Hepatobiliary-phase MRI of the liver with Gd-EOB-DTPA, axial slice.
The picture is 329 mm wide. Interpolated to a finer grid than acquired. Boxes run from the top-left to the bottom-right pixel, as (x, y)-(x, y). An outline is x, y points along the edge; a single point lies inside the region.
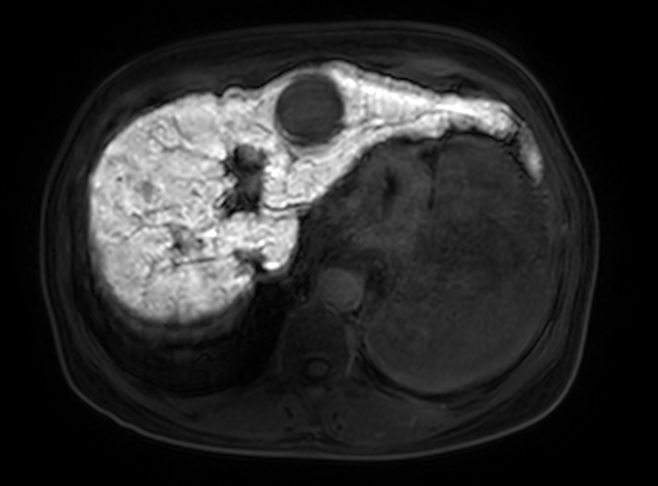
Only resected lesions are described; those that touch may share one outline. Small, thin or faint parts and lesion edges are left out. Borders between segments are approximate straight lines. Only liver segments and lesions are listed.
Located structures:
- Segment I: (273, 232)
- Segment II: (315, 123)
- Segment IV: (190, 138)
- Segment VII: (183, 293)
- Segment VIII: (140, 217)
- Lesion: (274, 74)-(343, 147); in segment II; 39 mm across on this slice; hypointense relative to the liver